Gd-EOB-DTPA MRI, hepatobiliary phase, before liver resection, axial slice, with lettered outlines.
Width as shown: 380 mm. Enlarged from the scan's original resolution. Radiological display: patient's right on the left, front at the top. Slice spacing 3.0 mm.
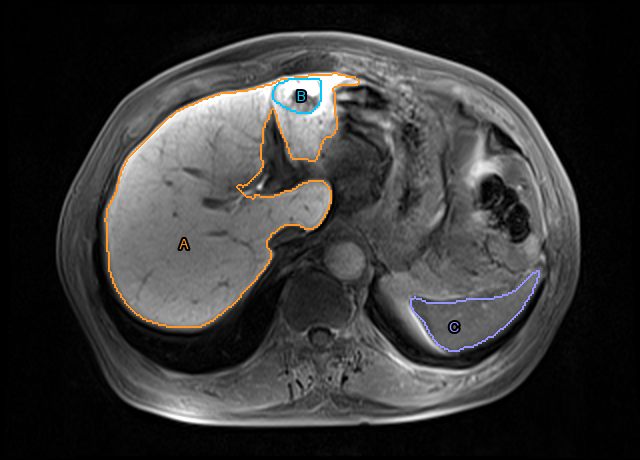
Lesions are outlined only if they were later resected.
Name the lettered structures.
A: liver
B: liver lesion (later resected)
C: spleen